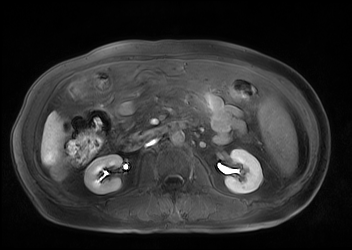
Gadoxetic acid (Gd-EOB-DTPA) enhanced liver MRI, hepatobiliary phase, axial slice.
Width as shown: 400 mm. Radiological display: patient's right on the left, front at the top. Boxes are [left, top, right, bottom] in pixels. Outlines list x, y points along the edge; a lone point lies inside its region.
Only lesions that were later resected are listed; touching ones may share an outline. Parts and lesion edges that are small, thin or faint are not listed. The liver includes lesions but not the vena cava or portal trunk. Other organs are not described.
Located structures:
- Liver: [41, 111, 61, 166]
- Spleen: [259, 103, 297, 173]
- Right paraspinal muscle group: [103, 194, 170, 220]
- Left paraspinal muscle group: (198, 205)
No lesion that was later resected is cut by this slice.